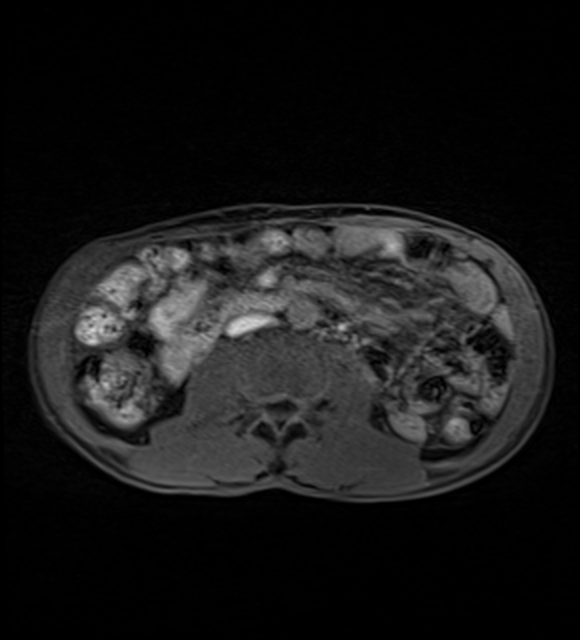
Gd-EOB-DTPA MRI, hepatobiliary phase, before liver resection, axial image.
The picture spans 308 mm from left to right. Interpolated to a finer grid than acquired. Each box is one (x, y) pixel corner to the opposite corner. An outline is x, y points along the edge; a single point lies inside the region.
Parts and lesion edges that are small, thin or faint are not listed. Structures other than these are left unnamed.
On this slice:
- Right back muscle group (paraspinal): outline 208,426 233,428 234,438 261,438 273,448 273,457 267,467 251,479 168,479 138,471 130,465 134,452 201,436
- Left back muscle group (paraspinal): (338, 461)